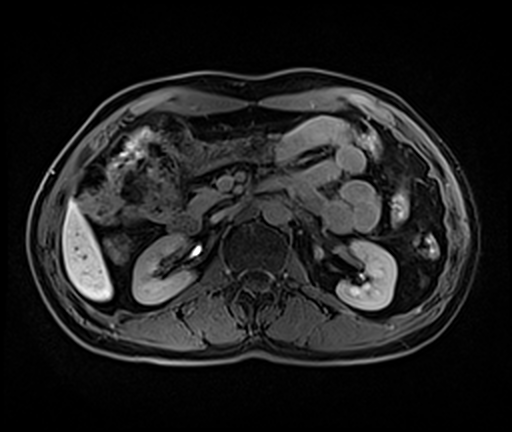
Preoperative liver MRI, hepatobiliary phase (gadoxetate), axial image.
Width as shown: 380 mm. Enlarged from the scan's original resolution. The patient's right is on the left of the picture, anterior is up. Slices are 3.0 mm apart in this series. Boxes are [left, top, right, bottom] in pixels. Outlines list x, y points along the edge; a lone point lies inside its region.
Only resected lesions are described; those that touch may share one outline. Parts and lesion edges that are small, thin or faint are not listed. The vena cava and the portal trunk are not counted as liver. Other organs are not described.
On this slice:
- Liver: [62, 202, 111, 299]
- Right paraspinal muscle group: [130, 296, 247, 347]
- Left paraspinal muscle group: [258, 298, 381, 347]
No lesion that was later resected is cut by this slice.